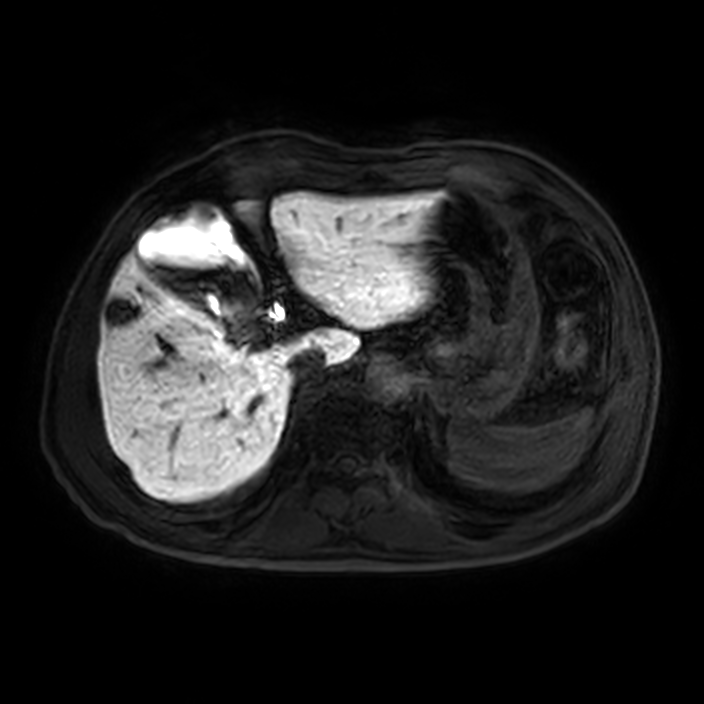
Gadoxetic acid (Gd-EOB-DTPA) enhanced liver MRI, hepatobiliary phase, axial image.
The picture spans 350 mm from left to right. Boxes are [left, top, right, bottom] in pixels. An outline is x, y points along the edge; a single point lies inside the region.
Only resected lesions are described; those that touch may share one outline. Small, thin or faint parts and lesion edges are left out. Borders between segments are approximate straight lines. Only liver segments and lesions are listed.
Segment I is seen at [288, 326, 359, 363]. Segment III lies at [270, 192, 437, 327]. Segment V lies at outline 132,248 143,279 188,310 199,312 217,326 222,338 242,348 285,348 289,354 287,361 275,367 102,399 98,375 102,312 114,278. Segment VI is seen at outline 276,366 285,366 289,374 285,415 277,443 259,469 227,489 187,501 156,497 136,481 130,466 110,443 102,400. The liver lesion lies at [102, 294, 143, 331], in segment V, measuring 21 mm on this slice, hypointense to the surrounding liver.